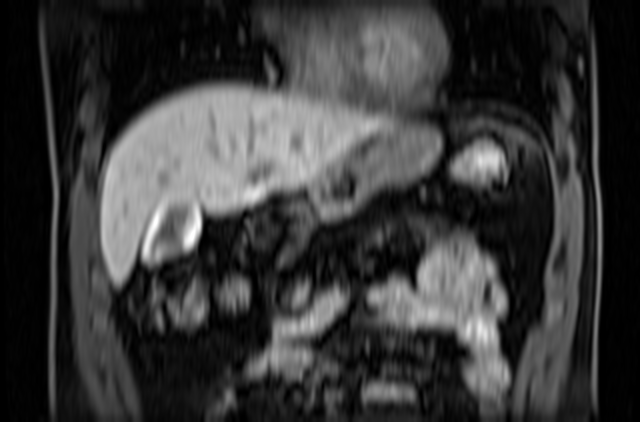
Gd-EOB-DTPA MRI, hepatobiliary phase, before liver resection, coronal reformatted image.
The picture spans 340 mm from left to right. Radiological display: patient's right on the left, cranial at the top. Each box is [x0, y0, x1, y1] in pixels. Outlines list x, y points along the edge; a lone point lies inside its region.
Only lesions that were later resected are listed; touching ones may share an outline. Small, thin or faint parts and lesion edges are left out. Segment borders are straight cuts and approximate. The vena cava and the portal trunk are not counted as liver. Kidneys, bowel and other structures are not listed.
{"liver": "outline 195,86 248,86 251,92 276,92 279,99 320,99 343,112 384,112 393,123 388,131 361,137 338,164 327,164 308,184 263,190 254,203 239,203 236,210 157,203 143,225 131,268 115,283 100,229 110,153 145,112"}